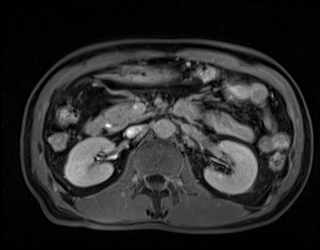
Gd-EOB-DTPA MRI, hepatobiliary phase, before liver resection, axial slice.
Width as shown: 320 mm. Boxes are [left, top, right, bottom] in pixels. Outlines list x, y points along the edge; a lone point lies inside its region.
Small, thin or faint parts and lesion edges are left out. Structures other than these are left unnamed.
Anatomy and findings:
- Right paraspinal muscle group (erector spinae): outline 124,190 132,191 135,195 146,195 151,199 153,208 147,211 147,218 137,220 98,220 85,215 76,207 78,199 84,200 96,196 122,192
- Left paraspinal muscle group (erector spinae): outline 183,193 236,205 242,210 242,214 209,225 173,223 165,219 166,214 162,211 161,201 164,197 175,197